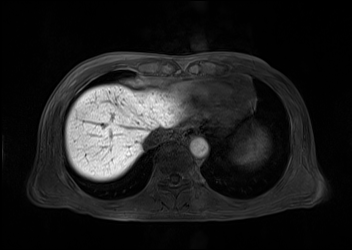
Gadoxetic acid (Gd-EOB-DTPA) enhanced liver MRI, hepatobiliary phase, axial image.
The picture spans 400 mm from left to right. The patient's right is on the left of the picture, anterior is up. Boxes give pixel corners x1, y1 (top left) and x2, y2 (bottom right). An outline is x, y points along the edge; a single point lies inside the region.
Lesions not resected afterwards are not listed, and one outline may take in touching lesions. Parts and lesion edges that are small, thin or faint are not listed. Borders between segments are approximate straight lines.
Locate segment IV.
Outline 102,85 117,85 130,88 134,91 148,91 158,125 148,131 91,89.
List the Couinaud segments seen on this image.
Segments II, IV, VII and VIII.
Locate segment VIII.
Outline 90,89 148,132 141,142 66,145 66,119 75,102.
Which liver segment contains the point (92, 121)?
Segment VIII.
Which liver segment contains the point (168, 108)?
Segment II.